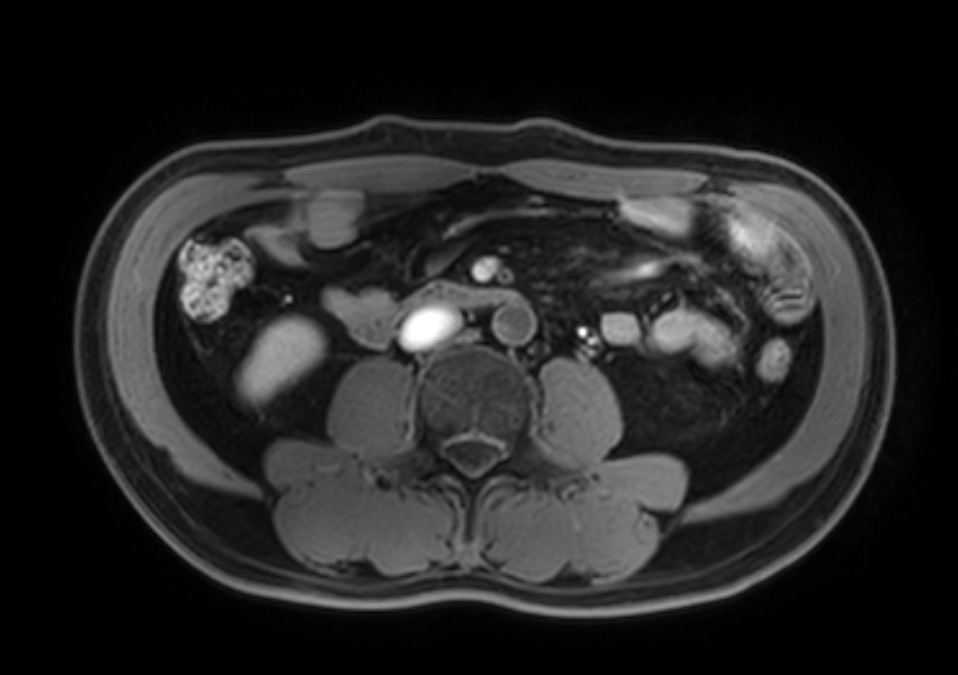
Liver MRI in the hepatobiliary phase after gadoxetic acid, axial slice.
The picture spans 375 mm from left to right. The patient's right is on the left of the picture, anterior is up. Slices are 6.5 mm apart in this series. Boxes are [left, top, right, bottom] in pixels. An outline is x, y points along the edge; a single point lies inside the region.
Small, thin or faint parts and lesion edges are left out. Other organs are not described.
The right back muscle group (paraspinal) lies at outline 361,467 378,484 426,493 446,507 452,524 449,546 428,567 386,578 366,557 355,559 342,574 331,574 307,567 283,547 275,527 278,502 307,485. The left back muscle group (paraspinal) is seen at outline 566,474 576,474 578,480 628,500 662,525 661,542 648,562 615,585 596,583 570,566 543,580 505,574 488,554 483,527 491,495 519,486 529,491 550,488.